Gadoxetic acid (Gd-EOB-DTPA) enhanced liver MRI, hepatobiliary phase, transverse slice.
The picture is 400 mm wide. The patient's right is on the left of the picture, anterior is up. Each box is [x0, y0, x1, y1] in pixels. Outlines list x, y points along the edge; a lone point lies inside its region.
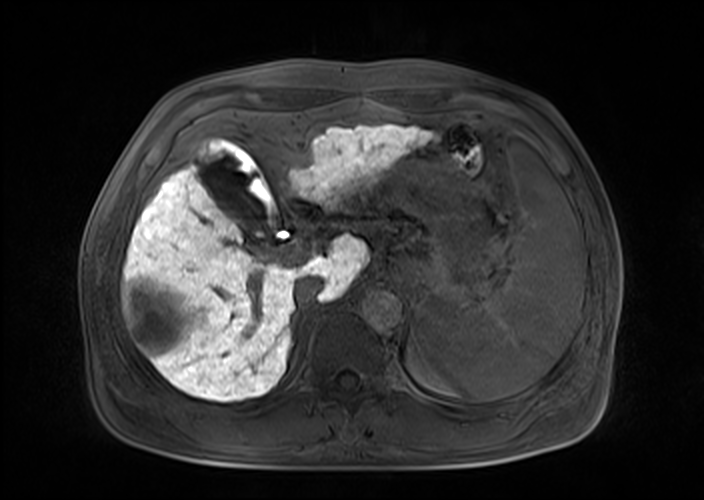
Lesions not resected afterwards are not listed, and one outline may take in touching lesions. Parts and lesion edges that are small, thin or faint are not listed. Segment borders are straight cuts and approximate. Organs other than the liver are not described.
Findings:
- Segment I: (348, 255)
- Segment III: (344, 158)
- Segment IV: (300, 179)
- Segment V: (182, 246)
- Segment VI: (220, 348)
- Hepatic lesion: [126, 278, 193, 355]; lying in segment VI; 46 mm across on this slice; hypointense relative to the liver